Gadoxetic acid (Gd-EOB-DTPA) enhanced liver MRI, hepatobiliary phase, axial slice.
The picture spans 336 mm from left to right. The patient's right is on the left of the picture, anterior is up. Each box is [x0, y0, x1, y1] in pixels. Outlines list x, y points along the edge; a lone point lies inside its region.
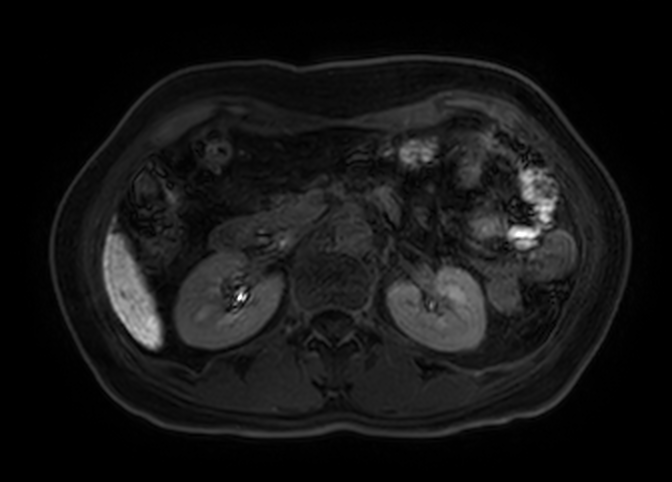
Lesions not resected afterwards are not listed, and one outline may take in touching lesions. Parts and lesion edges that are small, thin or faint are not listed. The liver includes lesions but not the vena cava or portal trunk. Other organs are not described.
The liver lies at outline 110,234 123,242 135,275 149,296 159,326 159,341 155,345 142,343 114,309 104,275 104,248.